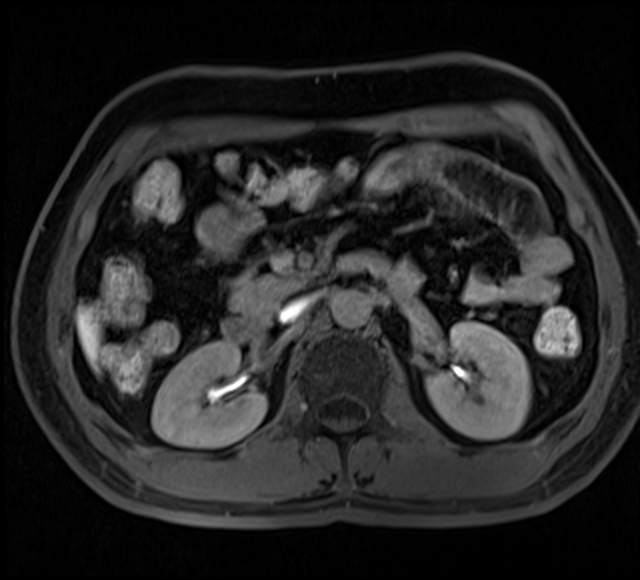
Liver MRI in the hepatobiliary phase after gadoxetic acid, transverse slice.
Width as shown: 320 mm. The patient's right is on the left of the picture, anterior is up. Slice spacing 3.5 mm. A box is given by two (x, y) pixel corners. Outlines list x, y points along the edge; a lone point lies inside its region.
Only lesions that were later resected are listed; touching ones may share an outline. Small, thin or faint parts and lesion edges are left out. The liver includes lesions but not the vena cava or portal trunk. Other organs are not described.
The liver is seen at outline (80, 312) (87, 312) (91, 316) (91, 321) (95, 324) (95, 331) (97, 332) (97, 337) (95, 338) (95, 353) (91, 357) (84, 347) (84, 342) (80, 335) (80, 328) (78, 327) (78, 316). The right back muscle group (paraspinal) lies at outline (278, 438) (291, 438) (296, 448) (305, 448) (318, 438) (329, 442) (337, 458) (335, 473) (324, 477) (311, 491) (275, 503) (220, 501) (186, 493) (152, 473) (152, 464) (160, 458) (235, 464) (240, 456). The left back muscle group (paraspinal) is seen at outline (366, 438) (375, 438) (380, 448) (386, 440) (425, 442) (468, 462) (533, 450) (541, 456) (541, 469) (517, 489) (493, 497) (384, 497) (366, 491) (376, 481) (373, 473) (358, 479) (352, 467) (352, 450).
No resected lesion lies on this slice.